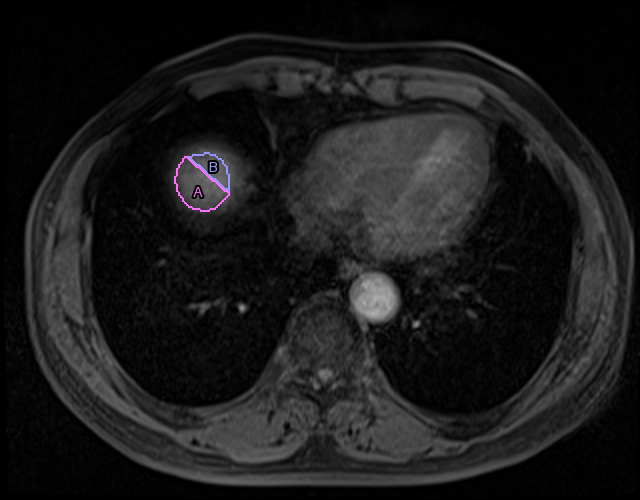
Liver MRI in the hepatobiliary phase after gadoxetic acid, axial slice, with lettered outlines.
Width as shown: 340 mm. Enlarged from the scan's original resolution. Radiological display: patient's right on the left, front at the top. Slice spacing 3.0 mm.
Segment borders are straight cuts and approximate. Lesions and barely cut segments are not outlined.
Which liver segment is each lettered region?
A: segment 8
B: segment 4